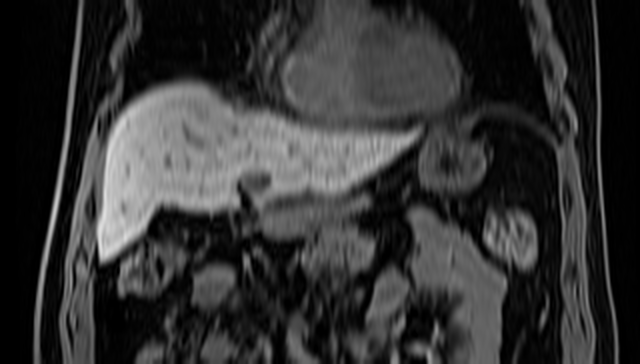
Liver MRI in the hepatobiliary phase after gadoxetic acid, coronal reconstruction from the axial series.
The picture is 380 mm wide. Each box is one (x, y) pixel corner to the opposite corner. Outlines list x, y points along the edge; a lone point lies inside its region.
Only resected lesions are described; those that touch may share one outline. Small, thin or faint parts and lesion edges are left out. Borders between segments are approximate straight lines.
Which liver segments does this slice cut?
Couinaud segments II, III, IV, V and VIII.
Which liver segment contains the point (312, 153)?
Couinaud segment II.
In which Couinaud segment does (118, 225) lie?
Couinaud segment V.
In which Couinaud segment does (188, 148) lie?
Couinaud segment IV.